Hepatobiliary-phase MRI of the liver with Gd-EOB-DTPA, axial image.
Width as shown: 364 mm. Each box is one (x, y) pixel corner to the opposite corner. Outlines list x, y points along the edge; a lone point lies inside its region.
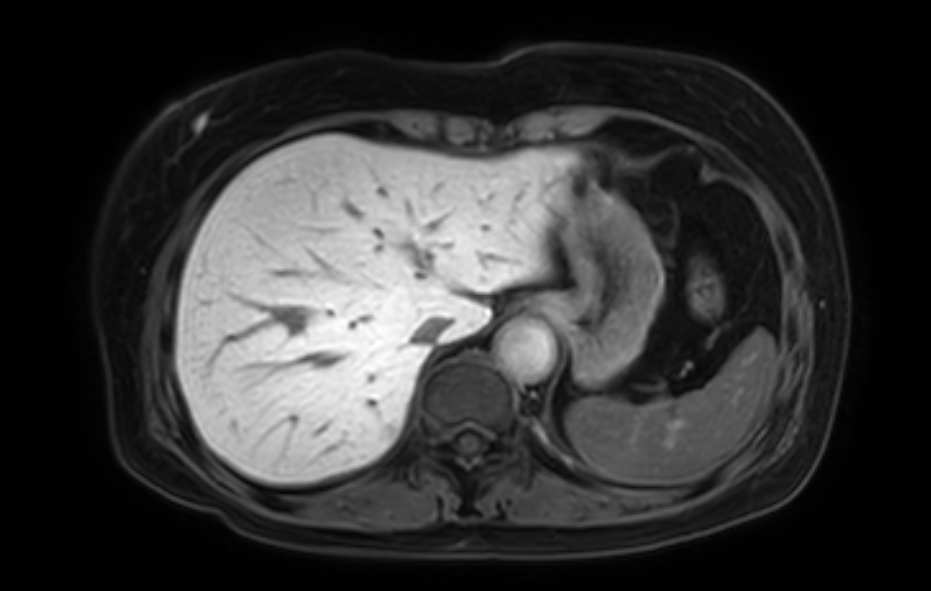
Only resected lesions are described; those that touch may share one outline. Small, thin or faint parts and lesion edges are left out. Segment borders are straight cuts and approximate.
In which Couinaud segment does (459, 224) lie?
S2.
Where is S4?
Outline 321,134 352,136 414,305 200,230 214,202 253,160.
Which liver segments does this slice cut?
S1, S2, S4, S7 and S8.